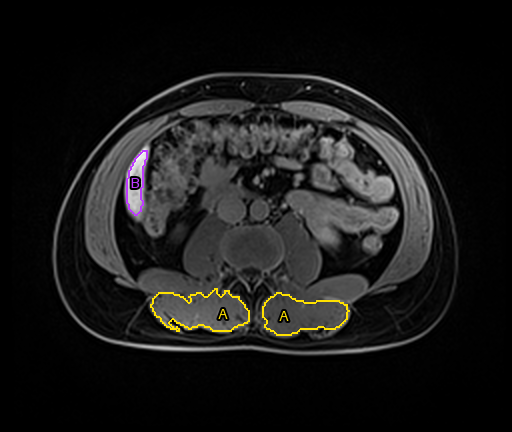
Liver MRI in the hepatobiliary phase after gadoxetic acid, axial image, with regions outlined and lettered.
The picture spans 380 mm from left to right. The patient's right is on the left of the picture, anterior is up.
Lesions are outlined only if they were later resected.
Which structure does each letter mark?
A: back muscle group (paraspinal)
B: liver